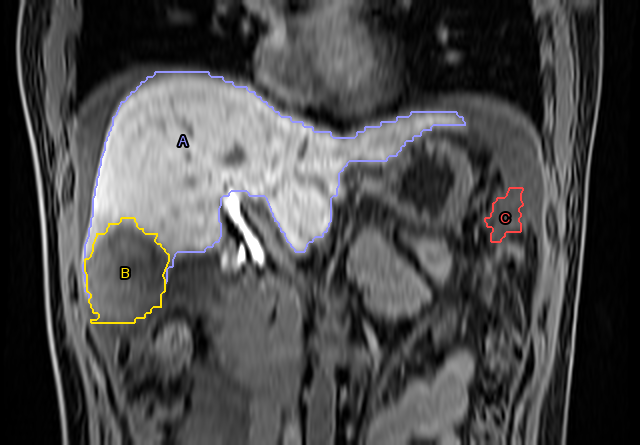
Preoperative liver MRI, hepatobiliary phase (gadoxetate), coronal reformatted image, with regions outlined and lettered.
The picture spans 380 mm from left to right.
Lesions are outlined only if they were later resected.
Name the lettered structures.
A: liver
B: lesion (later resected)
C: spleen